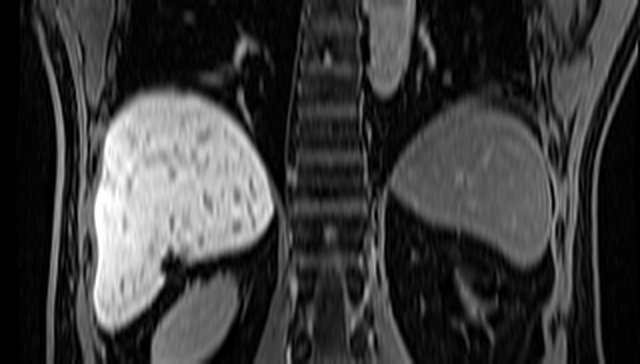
Gd-EOB-DTPA MRI, hepatobiliary phase, before liver resection, coronal reformatted image.
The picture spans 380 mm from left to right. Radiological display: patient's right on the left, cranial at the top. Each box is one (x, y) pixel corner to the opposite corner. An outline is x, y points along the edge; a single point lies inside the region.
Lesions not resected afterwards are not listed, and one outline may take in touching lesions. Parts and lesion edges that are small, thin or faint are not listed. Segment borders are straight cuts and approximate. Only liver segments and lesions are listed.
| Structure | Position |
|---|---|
| segment 6 | (132, 241) |
| segment 7 | (166, 149) |
No resected lesion lies on this slice.